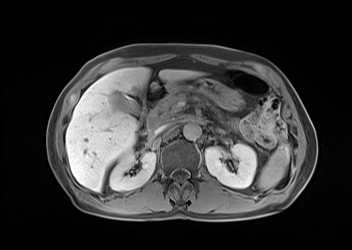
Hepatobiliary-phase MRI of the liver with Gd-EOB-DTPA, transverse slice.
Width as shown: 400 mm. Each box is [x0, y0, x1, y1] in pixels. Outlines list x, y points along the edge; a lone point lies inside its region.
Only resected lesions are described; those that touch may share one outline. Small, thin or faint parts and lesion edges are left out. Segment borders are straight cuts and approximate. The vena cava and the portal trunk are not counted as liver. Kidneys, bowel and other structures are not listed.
Liver: outline 134,67 150,68 150,74 147,79 147,84 143,90 143,94 132,95 128,92 113,90 110,94 110,103 116,111 127,114 134,119 136,125 135,142 121,152 105,168 101,191 95,191 81,184 71,170 66,145 67,130 77,104 84,93 92,85 102,77 114,71 and outline 163,69 199,71 200,72 205,72 205,75 196,76 194,78 182,78 181,79 169,81 168,80 163,80 159,76 159,72 160,72. The spleen occupies outline 277,153 281,155 281,158 284,163 282,173 280,174 280,176 277,178 275,182 273,182 271,185 261,186 261,173 263,172 265,166 269,163 269,161 272,159 272,157 275,156. The right paraspinal musculature is seen at outline 151,184 160,184 163,195 168,191 176,193 177,198 175,200 169,199 171,205 169,209 129,211 115,209 107,204 113,198 127,198. The left paraspinal musculature lies at outline 201,183 213,183 228,198 230,194 234,194 242,200 252,201 253,204 248,209 239,211 189,211 187,207 190,201 182,199 183,192 192,191 196,195.